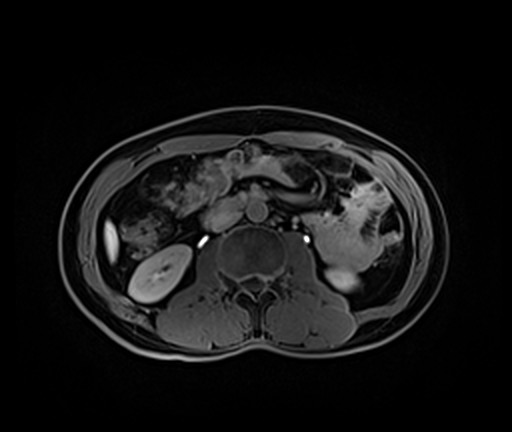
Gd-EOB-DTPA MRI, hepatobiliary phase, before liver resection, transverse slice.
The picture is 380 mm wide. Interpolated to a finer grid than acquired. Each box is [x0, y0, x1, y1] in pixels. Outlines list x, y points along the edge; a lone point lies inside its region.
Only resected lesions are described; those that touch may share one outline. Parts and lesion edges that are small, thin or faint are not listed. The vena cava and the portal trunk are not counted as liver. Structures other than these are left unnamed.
Liver: [106, 224, 117, 259]. The right paraspinal muscle group (erector spinae) lies at [156, 302, 249, 347]. The left paraspinal muscle group (erector spinae) is seen at [264, 292, 353, 345].
No lesion that was later resected is cut by this slice.